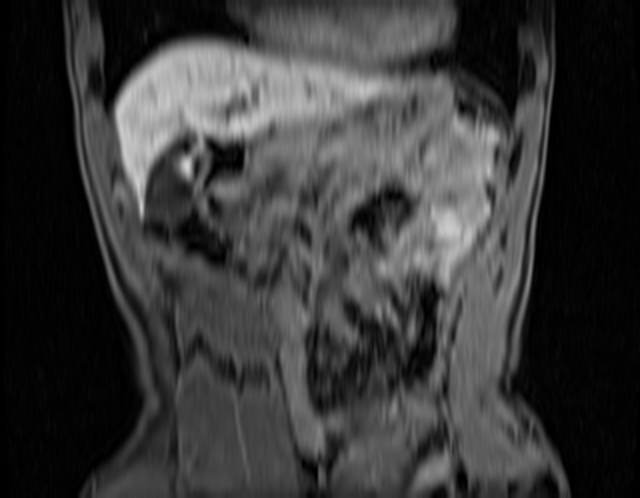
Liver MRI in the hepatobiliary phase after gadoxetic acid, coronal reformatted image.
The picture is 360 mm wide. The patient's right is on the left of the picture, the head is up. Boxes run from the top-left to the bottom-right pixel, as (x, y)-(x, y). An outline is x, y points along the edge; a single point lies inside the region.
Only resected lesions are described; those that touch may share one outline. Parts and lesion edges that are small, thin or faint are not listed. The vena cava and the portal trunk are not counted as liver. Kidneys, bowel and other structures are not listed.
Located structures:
- Liver: outline (185, 37) (224, 37) (235, 50) (254, 50) (257, 56) (318, 56) (321, 62) (384, 68) (397, 98) (375, 99) (342, 117) (319, 117) (298, 130) (269, 130) (266, 136) (195, 136) (185, 130) (165, 144) (147, 169) (143, 216) (137, 217) (140, 206) (120, 160) (112, 101) (141, 62) (158, 56) (167, 44) (181, 49)